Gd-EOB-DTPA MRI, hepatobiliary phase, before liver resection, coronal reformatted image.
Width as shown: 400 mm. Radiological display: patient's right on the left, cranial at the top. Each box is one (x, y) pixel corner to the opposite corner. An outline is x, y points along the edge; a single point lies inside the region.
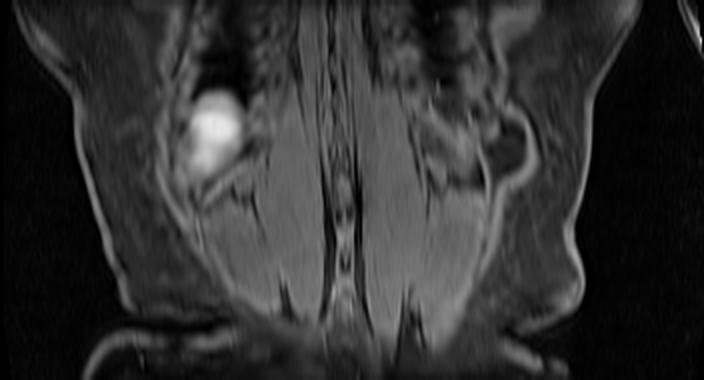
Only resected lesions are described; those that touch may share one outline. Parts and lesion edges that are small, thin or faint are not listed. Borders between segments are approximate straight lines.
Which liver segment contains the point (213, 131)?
Segment VII (right posterior section, superior).
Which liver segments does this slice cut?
Segment VII.